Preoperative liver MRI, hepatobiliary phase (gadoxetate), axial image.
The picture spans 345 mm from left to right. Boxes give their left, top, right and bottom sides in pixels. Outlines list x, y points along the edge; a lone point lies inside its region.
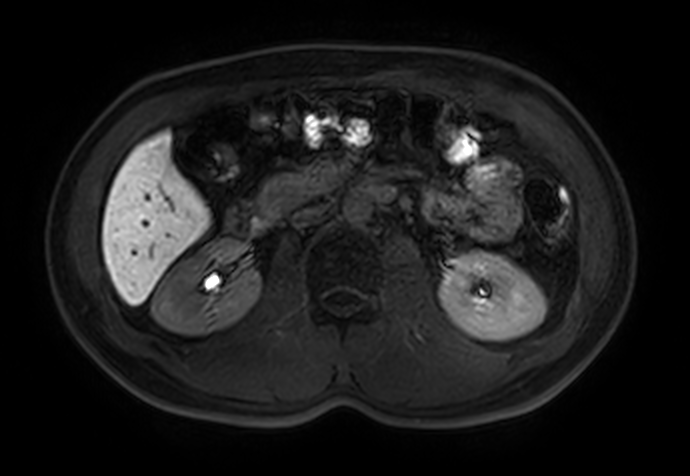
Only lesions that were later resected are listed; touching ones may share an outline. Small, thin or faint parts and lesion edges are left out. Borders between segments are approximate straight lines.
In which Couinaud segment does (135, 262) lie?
Couinaud segment VI.
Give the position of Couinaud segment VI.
Outline (104, 234) (195, 239) (171, 260) (143, 301) (130, 303) (110, 275) (104, 255).
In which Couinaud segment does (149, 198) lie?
Couinaud segment V.
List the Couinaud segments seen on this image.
Couinaud segments V and VI.
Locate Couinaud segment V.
Outline (160, 134) (169, 134) (169, 159) (207, 210) (205, 227) (197, 237) (104, 233) (106, 206) (118, 172) (140, 144).